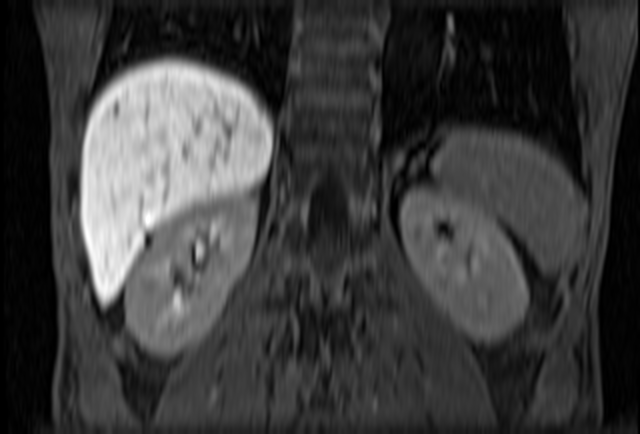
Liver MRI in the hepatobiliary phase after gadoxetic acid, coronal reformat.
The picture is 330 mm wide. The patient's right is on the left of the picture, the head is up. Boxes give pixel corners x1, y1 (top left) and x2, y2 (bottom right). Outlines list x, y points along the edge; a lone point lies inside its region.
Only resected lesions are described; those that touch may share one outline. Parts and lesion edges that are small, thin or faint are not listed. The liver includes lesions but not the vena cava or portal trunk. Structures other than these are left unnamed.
The liver is seen at x1=78 y1=61 x2=273 y2=311. Spleen: x1=432 y1=129 x2=577 y2=263.
No resected lesion lies on this slice.